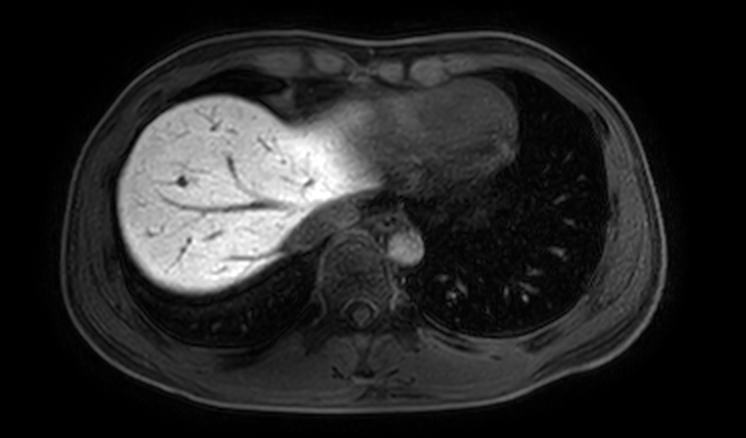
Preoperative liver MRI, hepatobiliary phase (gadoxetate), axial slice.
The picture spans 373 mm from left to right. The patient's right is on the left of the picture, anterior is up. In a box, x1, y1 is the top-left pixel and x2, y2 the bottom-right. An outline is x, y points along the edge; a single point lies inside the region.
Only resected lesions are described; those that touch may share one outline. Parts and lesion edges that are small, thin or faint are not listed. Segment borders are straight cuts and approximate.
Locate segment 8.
Outline 156,114 311,208 287,236 285,245 159,273 142,269 120,233 118,188 124,164 142,128.
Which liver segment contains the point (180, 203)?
Segment 8.
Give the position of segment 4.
Outline 192,96 229,96 280,122 305,126 315,203 310,207 298,201 158,115.
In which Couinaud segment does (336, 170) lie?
Segment 2.
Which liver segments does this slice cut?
Segments 2, 4, 7 and 8.